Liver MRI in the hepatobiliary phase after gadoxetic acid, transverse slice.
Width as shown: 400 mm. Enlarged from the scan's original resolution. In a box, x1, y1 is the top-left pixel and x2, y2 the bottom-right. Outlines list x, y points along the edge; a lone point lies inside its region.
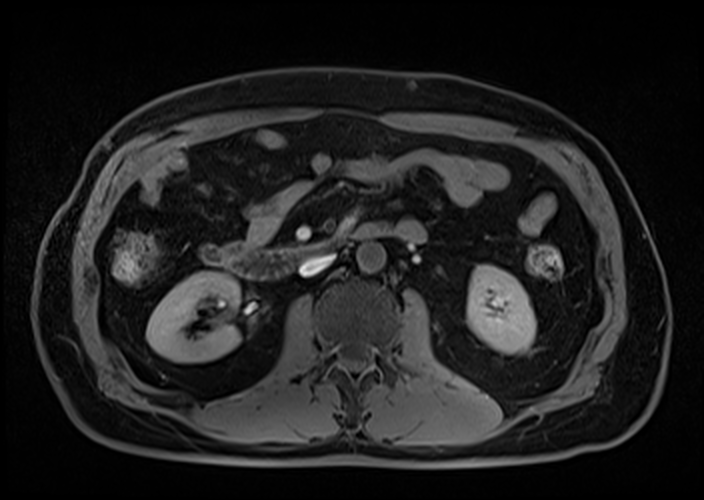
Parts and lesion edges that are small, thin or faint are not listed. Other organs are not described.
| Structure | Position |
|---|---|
| right paraspinal musculature | x1=198 y1=376 x2=341 y2=441 |
| left paraspinal musculature | x1=364 y1=380 x2=501 y2=443 |